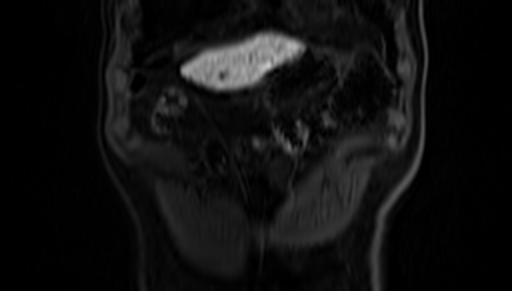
Hepatobiliary-phase MRI of the liver with Gd-EOB-DTPA, coronal reconstruction from the axial series.
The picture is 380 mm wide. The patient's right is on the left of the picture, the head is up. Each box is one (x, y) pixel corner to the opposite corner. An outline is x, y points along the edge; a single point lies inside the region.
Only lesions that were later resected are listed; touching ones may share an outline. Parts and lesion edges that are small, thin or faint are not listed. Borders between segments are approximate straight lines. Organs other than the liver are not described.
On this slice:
- S2: (267, 44)
- S3: (216, 72)
No lesion that was later resected is cut by this slice.